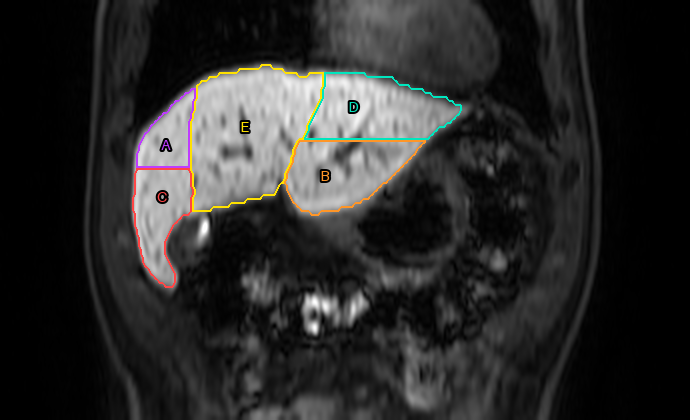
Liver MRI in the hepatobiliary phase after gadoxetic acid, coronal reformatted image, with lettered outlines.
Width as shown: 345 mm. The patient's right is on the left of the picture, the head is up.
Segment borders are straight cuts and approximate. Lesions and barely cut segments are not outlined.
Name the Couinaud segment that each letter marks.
A: Couinaud segment VIII
B: Couinaud segment III
C: Couinaud segment V
D: Couinaud segment II
E: Couinaud segment IV